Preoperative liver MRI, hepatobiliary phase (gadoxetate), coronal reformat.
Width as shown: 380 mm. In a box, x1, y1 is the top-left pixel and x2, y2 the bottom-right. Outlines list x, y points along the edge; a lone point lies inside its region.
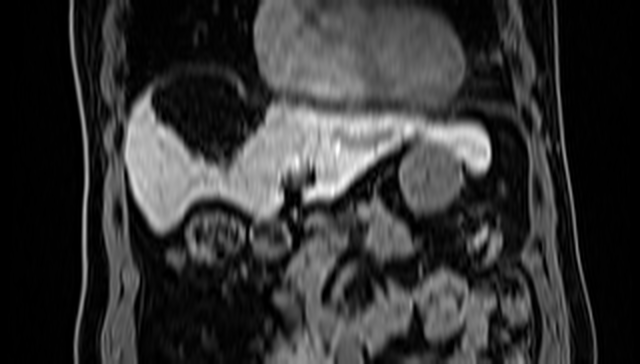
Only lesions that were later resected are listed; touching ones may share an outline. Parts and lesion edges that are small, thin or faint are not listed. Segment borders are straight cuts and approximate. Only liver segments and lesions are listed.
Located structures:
- Segment II (left lateral section, superior): (348, 142)
- Segment III (left lateral section, inferior): (323, 187)
- Segment IV (left medial section): (287, 141)
- Segment V (right anterior section, inferior): (164, 196)
- Segment VIII (right anterior section, superior): (150, 147)
This slice passes through no resected lesion.